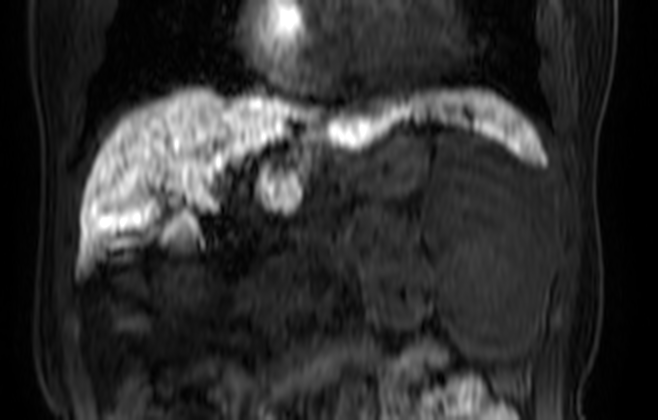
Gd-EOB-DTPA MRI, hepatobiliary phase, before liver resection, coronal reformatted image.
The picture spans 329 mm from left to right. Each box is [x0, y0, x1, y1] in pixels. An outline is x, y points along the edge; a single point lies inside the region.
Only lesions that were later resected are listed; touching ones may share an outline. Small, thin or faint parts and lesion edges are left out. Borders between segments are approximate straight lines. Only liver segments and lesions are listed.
On this slice:
- S1: [258, 180, 305, 207]
- S2: outline 449,88 490,88 512,100 535,125 545,166 525,167 504,143 477,135 476,127 450,115 407,115 398,127 360,151 347,151 324,139 280,139 288,96 332,108
- S4: outline 218,92 225,96 240,96 243,92 287,96 279,139 271,141 273,147 255,151 255,158 247,163 229,163 223,169 229,174 220,183
- S5: box [74, 184, 171, 279] and outline 164,184 209,184 207,190 219,196 219,215 215,215 210,207 199,207 200,199 187,199 182,191 167,191
- S8: [86, 84, 219, 183]
No resected lesion lies on this slice.